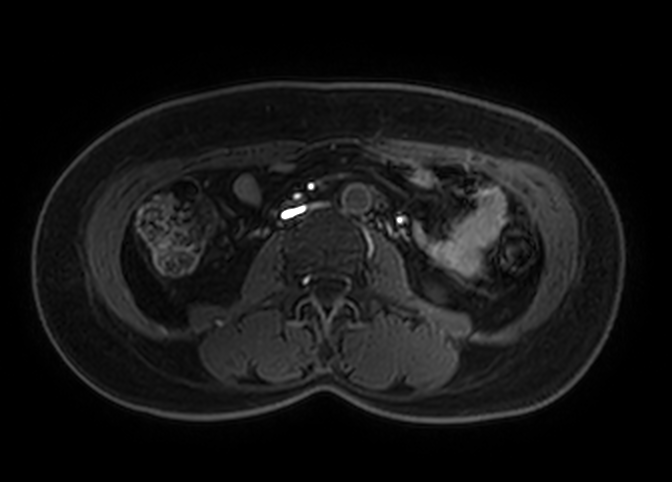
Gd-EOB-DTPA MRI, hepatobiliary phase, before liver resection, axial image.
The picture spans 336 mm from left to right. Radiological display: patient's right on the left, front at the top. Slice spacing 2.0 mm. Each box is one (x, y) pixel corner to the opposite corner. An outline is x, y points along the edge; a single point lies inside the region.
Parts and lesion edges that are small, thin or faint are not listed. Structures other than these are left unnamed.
Right paraspinal musculature: outline 268,312 281,312 282,322 295,320 314,340 319,340 315,361 303,370 299,381 264,381 250,361 243,375 226,375 220,383 200,355 200,344 238,320. The left paraspinal musculature lies at outline 376,314 405,318 414,330 418,324 439,330 459,356 451,377 425,387 408,385 401,377 389,387 368,387 356,381 344,359 342,342 346,334 361,334.